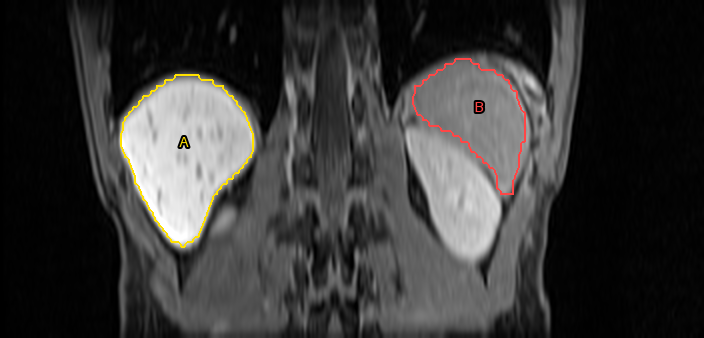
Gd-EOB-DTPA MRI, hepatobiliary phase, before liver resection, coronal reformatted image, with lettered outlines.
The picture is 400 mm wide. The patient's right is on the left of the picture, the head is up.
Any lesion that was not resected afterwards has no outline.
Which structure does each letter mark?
A: liver
B: spleen